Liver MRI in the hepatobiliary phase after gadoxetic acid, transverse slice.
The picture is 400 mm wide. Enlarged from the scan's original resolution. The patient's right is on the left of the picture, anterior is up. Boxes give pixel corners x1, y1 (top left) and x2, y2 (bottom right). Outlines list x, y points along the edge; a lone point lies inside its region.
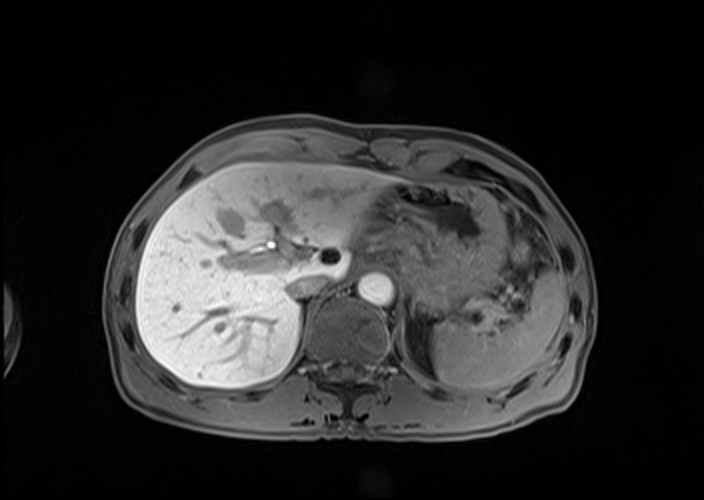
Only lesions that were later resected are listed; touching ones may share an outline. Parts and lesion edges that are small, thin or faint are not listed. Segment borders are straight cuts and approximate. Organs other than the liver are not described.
Couinaud segment I: outline 320,246 341,246 351,252 351,265 345,277 330,279 329,275 304,275 292,281 288,275 290,268 305,262 314,252 319,252. Couinaud segment III occupies outline 298,166 359,168 383,174 393,183 365,210 343,245 316,245 300,231 298,212 294,209. Couinaud segment IV lies at outline 238,162 297,164 293,207 285,201 274,201 263,210 271,237 257,247 246,245 180,201 196,184. Couinaud segment V: outline 178,200 253,248 243,251 256,268 266,274 287,274 291,283 285,291 140,331 136,284 142,254 158,218. Couinaud segment VI is seen at outline 284,292 293,296 299,306 295,349 281,373 249,387 212,389 186,383 158,363 140,339 142,330.
No resected lesion lies on this slice.